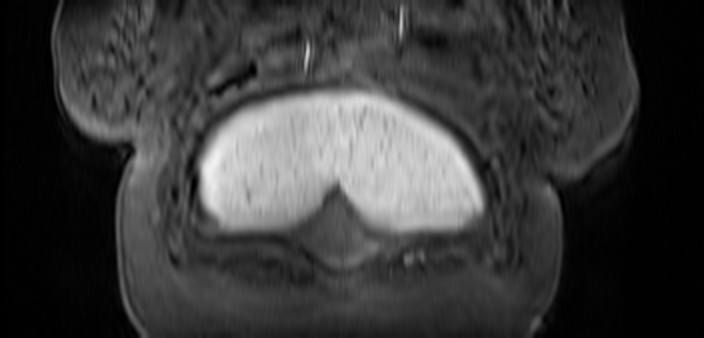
Hepatobiliary-phase MRI of the liver with Gd-EOB-DTPA, coronal reconstruction from the axial series.
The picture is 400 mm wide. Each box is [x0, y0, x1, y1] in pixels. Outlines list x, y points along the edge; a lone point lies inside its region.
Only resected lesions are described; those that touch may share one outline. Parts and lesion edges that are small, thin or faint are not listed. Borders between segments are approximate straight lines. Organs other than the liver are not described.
S2 is seen at outline 366,90 400,95 407,106 420,106 423,116 442,121 459,142 346,142 344,133 348,122 362,104. S3 occupies outline 346,143 459,143 469,154 475,178 481,180 481,194 487,209 481,210 478,216 470,216 466,226 449,226 446,231 387,231 384,226 373,226 358,215 336,179. S4 is seen at outline 314,85 365,90 343,133 335,183 323,191 315,209 298,216 294,226 229,226 221,216 201,210 194,180 202,170 196,165 204,157 202,143 214,117 257,95 284,95.
This slice passes through no resected lesion.